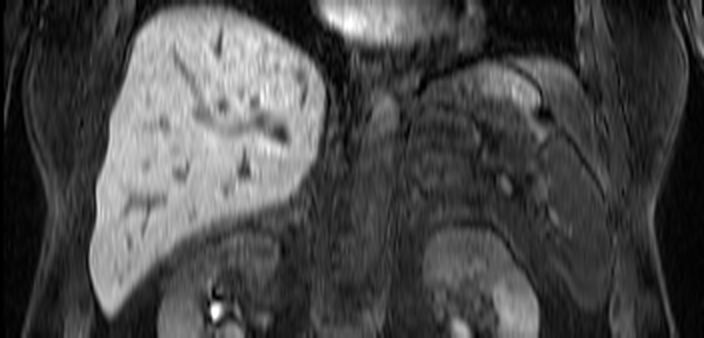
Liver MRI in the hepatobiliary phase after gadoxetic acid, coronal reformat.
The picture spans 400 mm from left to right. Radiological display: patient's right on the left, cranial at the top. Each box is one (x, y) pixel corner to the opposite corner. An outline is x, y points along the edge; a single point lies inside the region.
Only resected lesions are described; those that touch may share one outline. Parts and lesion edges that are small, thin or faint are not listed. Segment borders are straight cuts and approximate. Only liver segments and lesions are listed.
Segment 2 lies at (498, 89). Segment 5 lies at (90, 153) to (285, 316). Segment 6 occupies outline 287,153 315,153 315,162 311,165 305,178 301,180 297,194 291,194 288,200 283,200 280,205 274,205 276,186 284,183 282,178 284,170 277,168 276,165 281,158 286,157. Segment 7 is seen at outline 262,32 272,32 310,58 321,75 323,125 315,152 282,152 276,146 280,138 246,114 260,98 252,85 278,67 260,61 276,58 276,52 246,46. Segment 8 is seen at (106, 5) to (281, 152).
This slice passes through no resected lesion.